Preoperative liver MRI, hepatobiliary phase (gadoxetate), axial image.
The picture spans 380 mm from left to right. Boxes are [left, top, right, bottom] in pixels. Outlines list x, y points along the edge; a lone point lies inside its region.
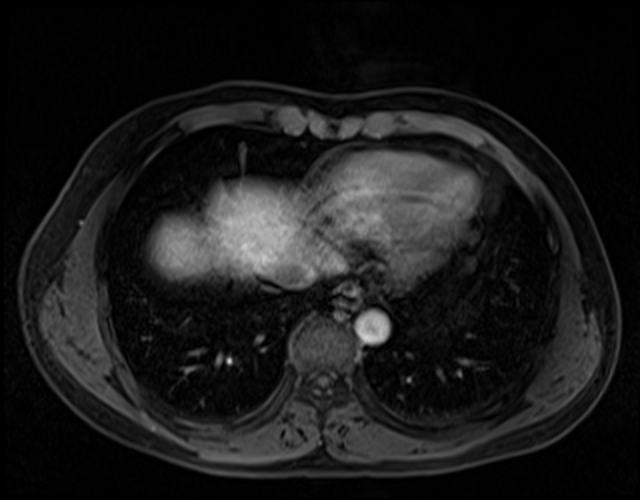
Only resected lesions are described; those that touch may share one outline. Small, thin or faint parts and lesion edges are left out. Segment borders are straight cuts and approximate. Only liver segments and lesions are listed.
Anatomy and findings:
- Segment IV (left medial section): outline 248,184 261,184 283,192 297,210 295,237 283,257 276,259 212,211 218,188
- Segment VIII (right anterior section, superior): outline 210,212 271,254 275,261 265,271 251,273 176,275 160,267 152,255 152,238 156,230 168,218 199,220
No resected lesion lies on this slice.